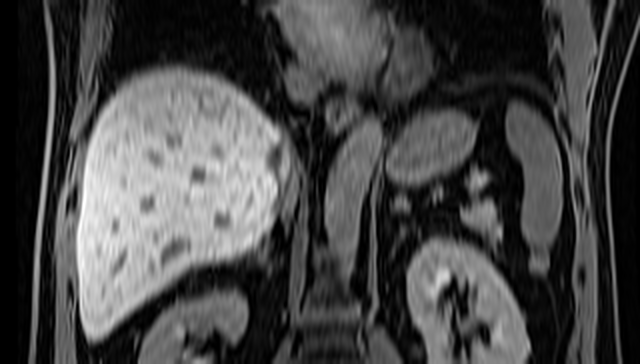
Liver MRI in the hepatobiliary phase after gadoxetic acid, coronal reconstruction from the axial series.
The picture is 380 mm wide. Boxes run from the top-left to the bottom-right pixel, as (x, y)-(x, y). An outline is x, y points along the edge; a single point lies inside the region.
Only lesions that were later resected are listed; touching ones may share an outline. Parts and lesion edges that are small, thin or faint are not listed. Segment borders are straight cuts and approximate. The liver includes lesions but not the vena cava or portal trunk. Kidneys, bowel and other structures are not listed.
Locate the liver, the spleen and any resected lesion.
Liver: outline (157, 66) (190, 66) (193, 71) (206, 71) (209, 76) (228, 81) (277, 132) (277, 150) (285, 170) (273, 198) (271, 226) (261, 233) (258, 242) (238, 257) (195, 262) (165, 282) (158, 292) (149, 292) (127, 317) (109, 329) (102, 343) (89, 343) (80, 312) (76, 251) (88, 147) (104, 107) (124, 82). The spleen is seen at outline (511, 101) (526, 101) (529, 106) (534, 106) (555, 137) (561, 168) (561, 200) (553, 228) (555, 236) (547, 238) (544, 252) (536, 246) (524, 226) (528, 178) (522, 170) (522, 158) (514, 155) (514, 147) (504, 135).
This slice passes through no resected lesion.